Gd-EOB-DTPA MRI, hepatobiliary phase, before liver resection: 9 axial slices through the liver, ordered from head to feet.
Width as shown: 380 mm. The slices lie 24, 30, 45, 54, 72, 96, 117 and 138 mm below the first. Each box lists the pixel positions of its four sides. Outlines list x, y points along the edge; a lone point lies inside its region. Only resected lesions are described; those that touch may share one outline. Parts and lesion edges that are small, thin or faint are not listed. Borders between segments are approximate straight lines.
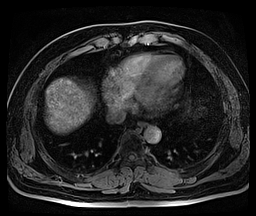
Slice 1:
Cuts S4, S7 and S8.
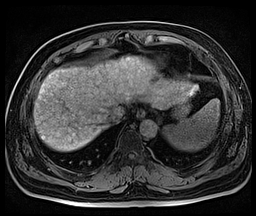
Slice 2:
Cuts S1, S2, S4, S7 and S8. Lesion 1 at left=149, top=76, right=160, bottom=84, in S2, longest diameter 19 mm here, hypointense to the surrounding liver.
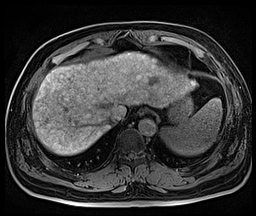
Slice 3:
Cuts S1, S2, S4, S7 and S8. Lesion 1 at left=149, top=76, right=159, bottom=85, located in S2, measuring 20 mm on this slice, hypointense to the surrounding liver.
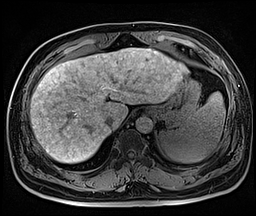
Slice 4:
Cuts S1, S2, S4, S7 and S8.
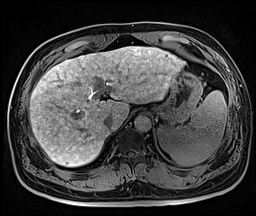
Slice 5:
Cuts S1, S2, S4, S7 and S8.
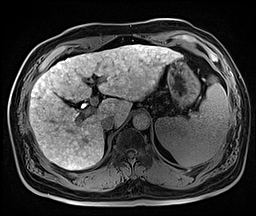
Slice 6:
Cuts S1, S3, S4, S5 and S6.
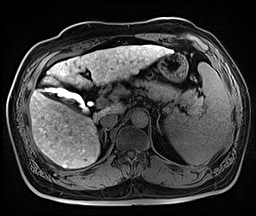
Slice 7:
Cuts S1, S3, S4, S5 and S6.
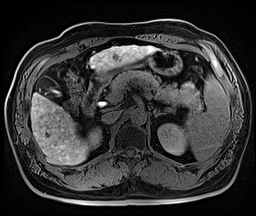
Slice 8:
Cuts S3, S5 and S6. Lesion 2 at left=113, top=54, right=119, bottom=59, located in S3, 11 mm across on this slice, hypointense to the surrounding liver.
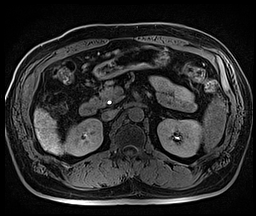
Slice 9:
Cuts the liver.
Impression: lesion 1 in S2, up to 20 mm across; lesion 2 in S3, up to 11 mm across; later resected.